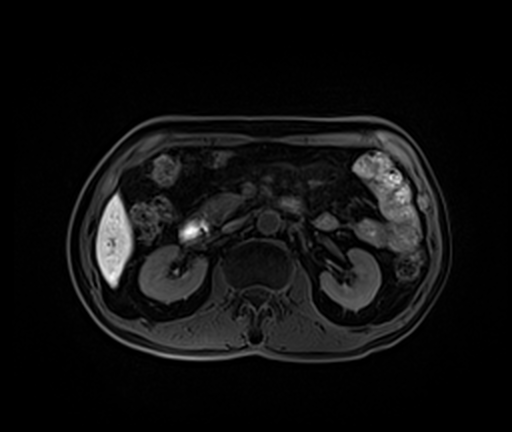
Liver MRI in the hepatobiliary phase after gadoxetic acid, axial image.
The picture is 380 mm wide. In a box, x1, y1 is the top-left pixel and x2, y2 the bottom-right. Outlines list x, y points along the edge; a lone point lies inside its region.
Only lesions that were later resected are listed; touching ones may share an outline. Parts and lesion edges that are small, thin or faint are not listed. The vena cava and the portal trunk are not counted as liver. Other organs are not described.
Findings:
- Liver: outline 114,196 119,198 129,226 129,255 123,262 117,283 110,285 98,263 96,242 104,210
- Right paraspinal musculature: outline 218,308 231,308 232,320 238,316 249,318 249,333 243,343 225,347 180,347 164,343 152,333 154,328 175,328 194,318 211,314
- Left paraspinal musculature: outline 276,312 295,312 302,318 307,318 320,332 343,330 346,334 365,334 365,339 345,349 286,349 285,345 278,349 268,343 266,333 266,326
No lesion that was later resected is cut by this slice.